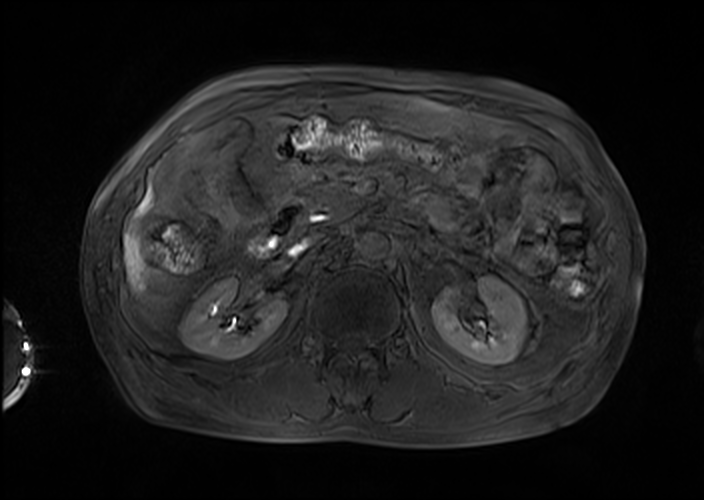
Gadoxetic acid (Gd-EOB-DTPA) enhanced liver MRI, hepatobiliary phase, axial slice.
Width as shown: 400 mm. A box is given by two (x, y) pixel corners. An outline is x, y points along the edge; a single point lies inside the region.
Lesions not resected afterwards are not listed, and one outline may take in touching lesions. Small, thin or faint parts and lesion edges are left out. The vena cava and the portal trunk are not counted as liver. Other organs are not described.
{"liver": "(124, 236)-(143, 291)", "right back muscle group (paraspinal)": "(279, 393)", "left back muscle group (paraspinal)": "(409, 385)"}
No lesion that was later resected is cut by this slice.